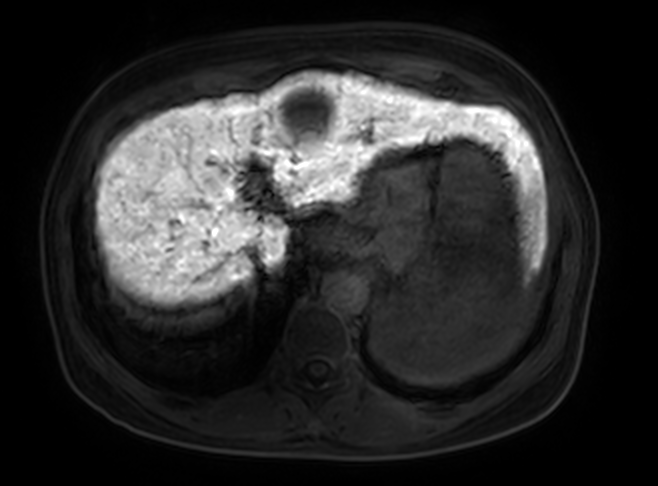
Hepatobiliary-phase MRI of the liver with Gd-EOB-DTPA, transverse slice.
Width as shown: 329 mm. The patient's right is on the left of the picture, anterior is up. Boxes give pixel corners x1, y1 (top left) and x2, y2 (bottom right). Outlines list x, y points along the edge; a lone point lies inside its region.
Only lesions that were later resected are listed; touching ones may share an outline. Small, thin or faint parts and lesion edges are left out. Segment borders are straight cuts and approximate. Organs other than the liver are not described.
S1: outline 256,208 279,214 285,225 291,228 285,261 281,269 273,273 268,273 258,250 252,247 252,216. S2 lies at outline 324,70 355,70 452,104 513,114 531,138 545,192 537,273 524,279 512,174 475,137 382,151 357,170 349,197 290,203 272,166 254,167 238,94 263,94 292,74. S4 occupies outline 230,94 237,94 253,162 253,167 241,170 237,184 241,201 255,208 251,231 120,137 132,124 152,114. S7 lies at outline 238,252 245,252 243,255 251,260 255,268 253,277 247,281 240,279 227,293 207,303 144,309 124,299 106,279. S8 occupies outline 118,138 245,226 251,232 251,247 231,255 104,275 100,248 94,237 94,190 100,168. The focal liver lesion lies at outline 304,88 323,90 331,100 333,117 329,127 317,137 302,137 294,133 286,127 278,113 284,98, lying in S2, 28 mm across on this slice, hypointense relative to the liver.